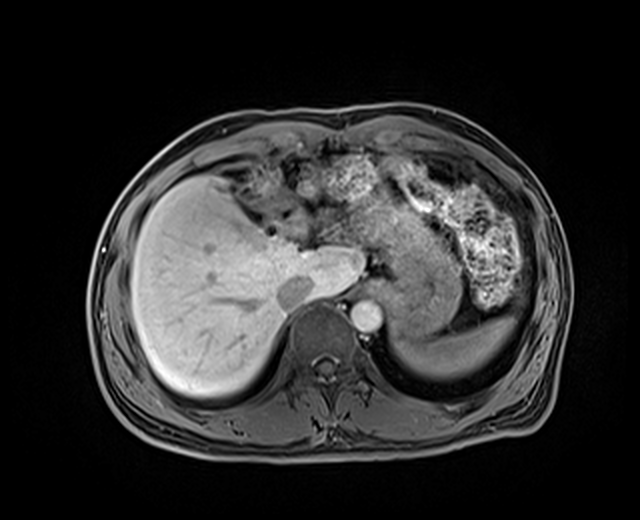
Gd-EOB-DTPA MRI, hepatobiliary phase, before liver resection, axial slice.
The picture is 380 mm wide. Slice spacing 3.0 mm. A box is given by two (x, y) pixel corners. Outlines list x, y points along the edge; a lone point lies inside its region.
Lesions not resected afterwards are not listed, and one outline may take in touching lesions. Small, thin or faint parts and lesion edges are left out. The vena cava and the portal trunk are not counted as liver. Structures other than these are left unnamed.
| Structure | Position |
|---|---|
| liver | outline (204, 172) (223, 176) (247, 219) (298, 252) (318, 246) (343, 246) (361, 252) (365, 258) (361, 277) (343, 293) (331, 297) (312, 297) (314, 280) (307, 273) (294, 273) (280, 283) (277, 301) (283, 317) (271, 336) (261, 369) (235, 393) (213, 397) (180, 393) (154, 371) (140, 343) (128, 277) (148, 208) (176, 182) |
| spleen | outline (502, 318) (513, 318) (515, 327) (471, 371) (428, 375) (408, 363) (394, 347) (396, 340) (408, 346) (431, 346) (432, 342) (451, 340) (472, 330) (481, 330) |
This slice passes through no resected lesion.